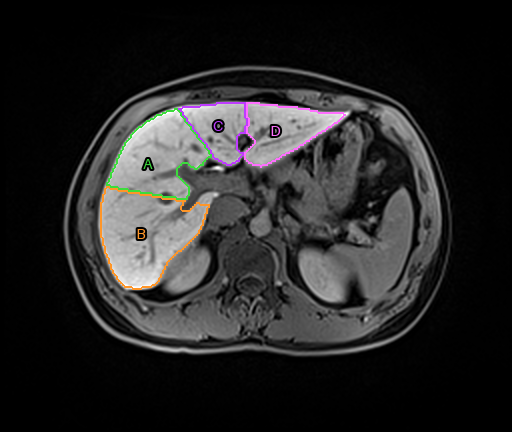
Preoperative liver MRI, hepatobiliary phase (gadoxetate), axial image, with lettered outlines.
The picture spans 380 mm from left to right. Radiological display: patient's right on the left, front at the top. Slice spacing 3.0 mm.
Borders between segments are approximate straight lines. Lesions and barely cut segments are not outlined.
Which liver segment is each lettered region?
A: S5
B: S6
C: S4
D: S3